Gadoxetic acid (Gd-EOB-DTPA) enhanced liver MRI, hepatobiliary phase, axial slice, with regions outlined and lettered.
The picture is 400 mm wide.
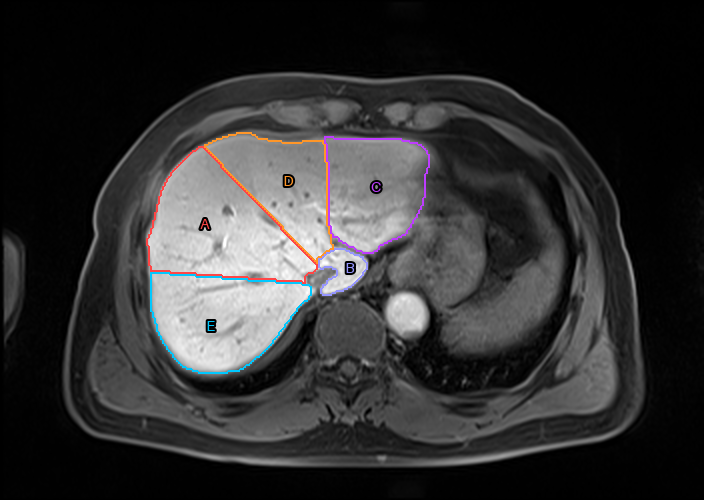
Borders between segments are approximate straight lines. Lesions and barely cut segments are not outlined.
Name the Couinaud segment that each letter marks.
A: segment VIII
B: segment I
C: segment II
D: segment IV
E: segment VII